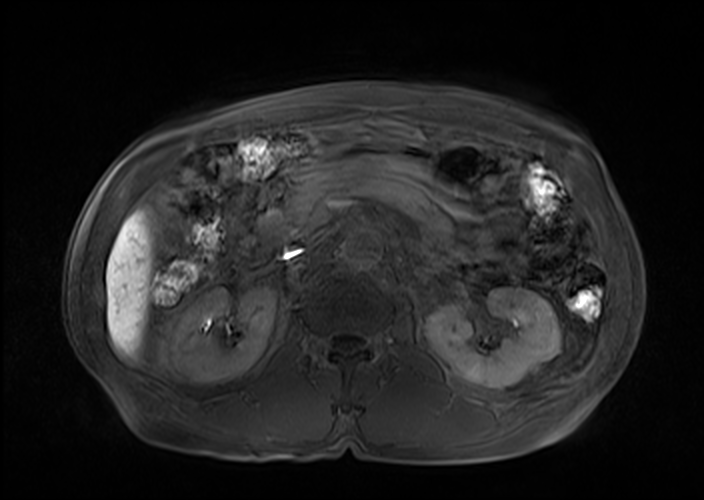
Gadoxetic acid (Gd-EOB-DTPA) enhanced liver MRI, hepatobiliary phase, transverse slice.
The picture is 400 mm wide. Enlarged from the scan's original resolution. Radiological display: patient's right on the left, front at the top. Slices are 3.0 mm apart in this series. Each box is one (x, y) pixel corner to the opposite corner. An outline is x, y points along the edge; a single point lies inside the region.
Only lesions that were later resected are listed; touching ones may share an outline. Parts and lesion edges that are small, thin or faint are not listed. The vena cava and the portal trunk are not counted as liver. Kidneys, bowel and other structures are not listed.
The liver occupies (108, 208) to (153, 355). Right paraspinal musculature: (289, 408). The left paraspinal musculature lies at (354, 368) to (495, 445).
No resected lesion lies on this slice.